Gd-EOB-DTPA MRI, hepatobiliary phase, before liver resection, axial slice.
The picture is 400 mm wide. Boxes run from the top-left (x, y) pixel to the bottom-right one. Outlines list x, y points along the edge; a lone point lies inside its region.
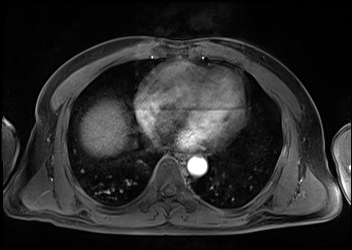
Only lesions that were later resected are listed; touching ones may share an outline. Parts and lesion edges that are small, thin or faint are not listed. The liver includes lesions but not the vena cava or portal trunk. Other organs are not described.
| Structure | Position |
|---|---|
| liver | (82, 103) to (125, 154) |
No lesion that was later resected is cut by this slice.